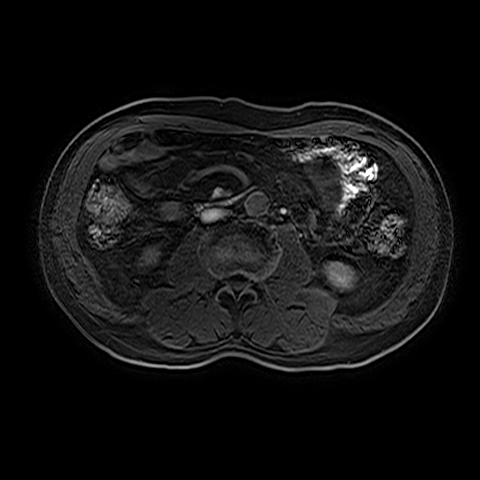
Liver MRI in the hepatobiliary phase after gadoxetic acid, transverse slice.
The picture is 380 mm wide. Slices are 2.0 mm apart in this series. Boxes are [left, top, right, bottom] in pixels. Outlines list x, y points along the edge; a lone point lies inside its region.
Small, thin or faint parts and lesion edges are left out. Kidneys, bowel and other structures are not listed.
The right paraspinal muscle group lies at outline 191,293 199,294 206,302 214,296 228,306 231,309 231,331 214,341 195,339 187,348 174,348 157,341 147,330 148,314 162,304 180,300. The left paraspinal muscle group occupies outline 269,298 275,302 284,302 292,309 303,309 323,319 328,330 322,343 307,352 282,353 273,345 265,347 254,342 246,321 247,310 257,304 264,304.